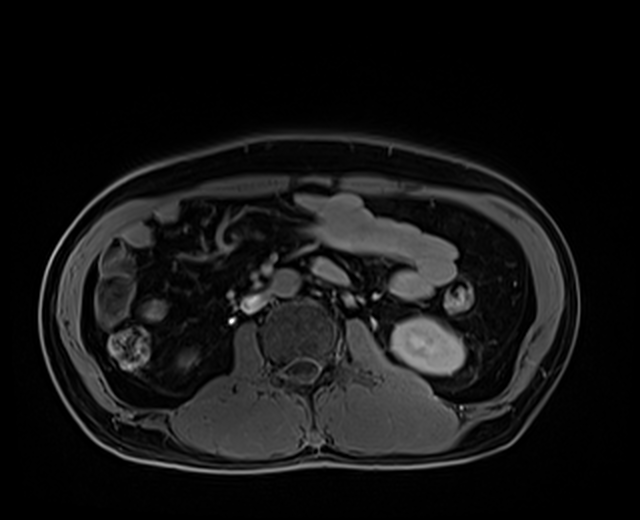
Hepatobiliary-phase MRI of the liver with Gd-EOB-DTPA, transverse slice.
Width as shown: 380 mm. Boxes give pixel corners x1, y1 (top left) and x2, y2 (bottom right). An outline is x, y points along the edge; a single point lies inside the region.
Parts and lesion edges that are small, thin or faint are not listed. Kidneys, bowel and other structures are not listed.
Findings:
- Right back muscle group (paraspinal): x1=176 y1=392 x2=307 y2=455
- Left back muscle group (paraspinal): x1=316 y1=382 x2=455 y2=451